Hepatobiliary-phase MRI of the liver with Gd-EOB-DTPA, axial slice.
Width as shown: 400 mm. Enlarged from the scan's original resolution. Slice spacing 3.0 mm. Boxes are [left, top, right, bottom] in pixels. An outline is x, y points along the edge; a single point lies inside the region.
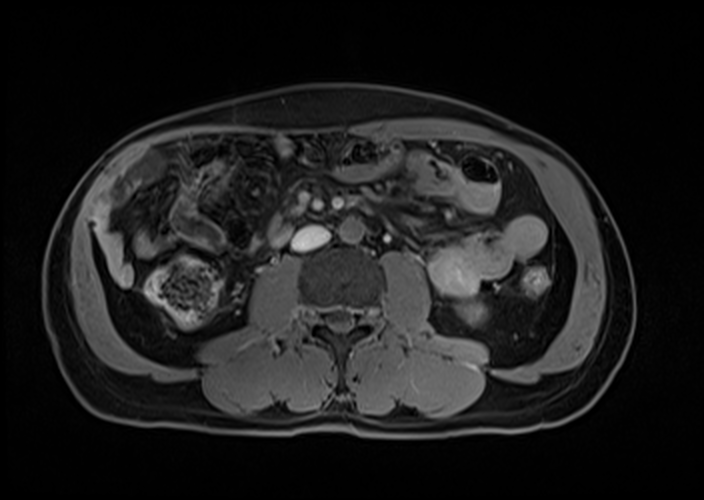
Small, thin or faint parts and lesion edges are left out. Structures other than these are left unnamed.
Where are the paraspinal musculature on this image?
The right paraspinal musculature is seen at outline 278,332 301,334 294,356 304,348 317,348 327,358 331,380 327,399 317,411 294,411 275,401 245,413 220,409 208,397 208,376 230,360 267,344. The left paraspinal musculature is seen at outline 388,332 399,336 410,354 425,352 469,366 481,376 483,389 451,415 428,415 405,403 396,403 387,415 360,415 356,400 350,397 352,364 362,352 381,352.